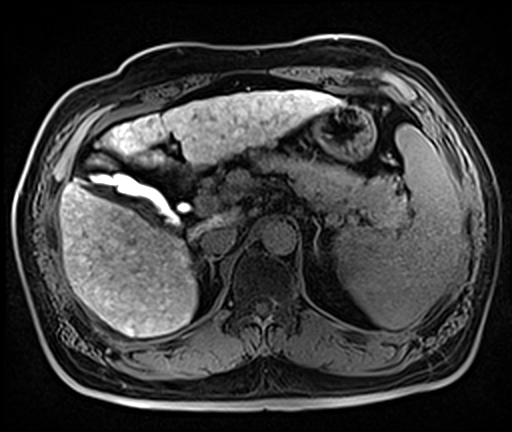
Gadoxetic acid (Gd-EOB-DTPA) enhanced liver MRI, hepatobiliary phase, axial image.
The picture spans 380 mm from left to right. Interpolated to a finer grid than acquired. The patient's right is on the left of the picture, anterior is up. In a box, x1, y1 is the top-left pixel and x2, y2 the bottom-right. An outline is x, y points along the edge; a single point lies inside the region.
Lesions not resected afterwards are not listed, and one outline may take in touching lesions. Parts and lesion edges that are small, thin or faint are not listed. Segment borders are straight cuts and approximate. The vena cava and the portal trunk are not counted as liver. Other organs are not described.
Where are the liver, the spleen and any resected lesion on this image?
Liver: box x1=60 y1=184 x2=197 y2=337 and outline 270,90 311,90 327,94 339,103 312,113 271,141 246,145 239,151 205,163 192,163 186,159 182,142 171,131 149,146 150,152 159,152 163,156 163,161 157,163 144,161 139,155 124,155 102,143 104,136 116,126 154,114 163,116 168,110 196,100. The spleen occupies outline 402,126 415,128 429,142 451,182 459,241 443,291 411,321 392,327 378,323 356,299 336,244 360,230 399,236 412,229 418,210 396,139.